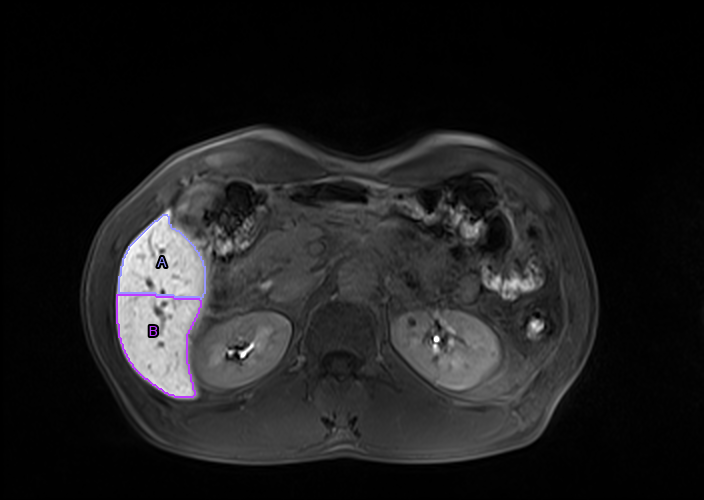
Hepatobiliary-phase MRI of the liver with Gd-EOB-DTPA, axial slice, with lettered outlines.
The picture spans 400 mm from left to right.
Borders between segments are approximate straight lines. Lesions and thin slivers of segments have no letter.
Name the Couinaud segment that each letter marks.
A: segment 5
B: segment 6